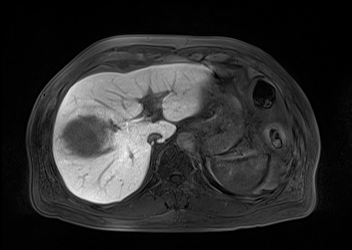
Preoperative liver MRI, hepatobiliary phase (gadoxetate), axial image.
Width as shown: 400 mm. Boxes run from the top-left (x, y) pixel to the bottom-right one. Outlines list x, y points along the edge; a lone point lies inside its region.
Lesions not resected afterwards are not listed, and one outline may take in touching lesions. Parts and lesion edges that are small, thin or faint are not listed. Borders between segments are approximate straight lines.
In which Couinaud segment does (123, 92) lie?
Couinaud segment IV.
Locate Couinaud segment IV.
Outline 158,65 161,65 161,95 149,90 139,100 142,108 136,117 137,119 141,119 139,120 142,122 147,122 148,128 73,85 84,78 98,73 114,72 123,74.
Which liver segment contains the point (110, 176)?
Couinaud segment VII.
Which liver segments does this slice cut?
Couinaud segments I, III, IV, VII and VIII.
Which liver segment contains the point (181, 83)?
Couinaud segment III.
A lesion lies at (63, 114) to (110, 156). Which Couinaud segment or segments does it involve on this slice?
Couinaud segment VIII.